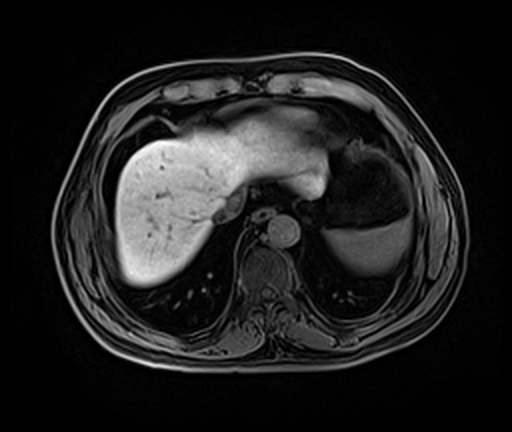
Liver MRI in the hepatobiliary phase after gadoxetic acid, axial slice.
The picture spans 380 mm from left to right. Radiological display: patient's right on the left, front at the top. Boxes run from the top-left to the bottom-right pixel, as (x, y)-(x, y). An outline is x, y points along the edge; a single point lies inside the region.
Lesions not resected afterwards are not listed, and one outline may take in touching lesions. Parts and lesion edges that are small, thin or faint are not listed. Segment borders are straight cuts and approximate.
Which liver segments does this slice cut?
S2, S4, S7 and S8.
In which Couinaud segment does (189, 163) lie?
S4.
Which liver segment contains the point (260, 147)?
S2.
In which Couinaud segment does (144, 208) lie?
S8.